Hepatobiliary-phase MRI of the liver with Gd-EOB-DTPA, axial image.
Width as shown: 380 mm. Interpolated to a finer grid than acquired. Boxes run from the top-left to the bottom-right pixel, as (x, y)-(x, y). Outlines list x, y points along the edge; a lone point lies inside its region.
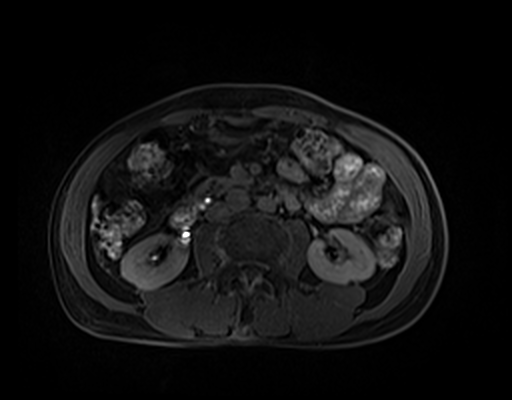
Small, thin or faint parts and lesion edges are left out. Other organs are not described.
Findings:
- Right paraspinal muscle group: outline (202, 282) (211, 282) (220, 296) (232, 290) (239, 294) (241, 317) (229, 333) (208, 333) (198, 327) (197, 333) (191, 337) (172, 337) (162, 333) (144, 319) (144, 310) (148, 306) (176, 294) (183, 294)
- Left paraspinal muscle group: outline (286, 290) (303, 290) (320, 298) (351, 306) (353, 321) (333, 337) (258, 333) (254, 329) (258, 302) (274, 292) (281, 296)